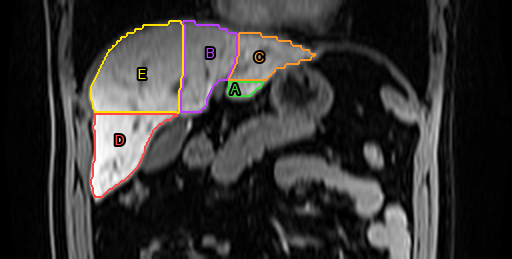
Gadoxetic acid (Gd-EOB-DTPA) enhanced liver MRI, hepatobiliary phase, coronal reformatted image, with lettered outlines.
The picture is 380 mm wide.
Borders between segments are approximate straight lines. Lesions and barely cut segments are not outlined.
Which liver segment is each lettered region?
A: Couinaud segment III
B: Couinaud segment IV
C: Couinaud segment II
D: Couinaud segment V
E: Couinaud segment VIII